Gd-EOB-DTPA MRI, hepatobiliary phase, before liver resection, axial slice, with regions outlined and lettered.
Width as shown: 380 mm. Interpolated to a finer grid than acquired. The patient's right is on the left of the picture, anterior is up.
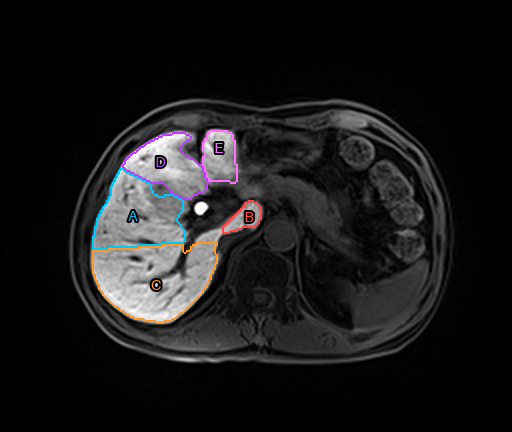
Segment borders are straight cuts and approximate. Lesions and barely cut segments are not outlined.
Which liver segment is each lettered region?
A: segment 5
B: segment 1
C: segment 6
D: segment 4
E: segment 3